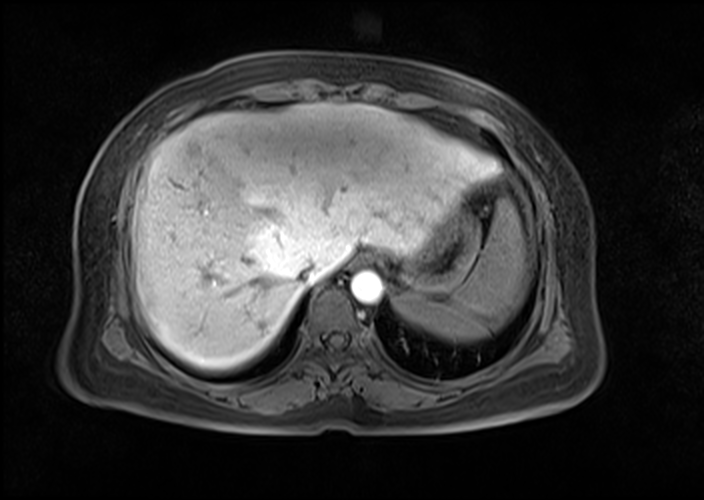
Preoperative liver MRI, hepatobiliary phase (gadoxetate), transverse slice.
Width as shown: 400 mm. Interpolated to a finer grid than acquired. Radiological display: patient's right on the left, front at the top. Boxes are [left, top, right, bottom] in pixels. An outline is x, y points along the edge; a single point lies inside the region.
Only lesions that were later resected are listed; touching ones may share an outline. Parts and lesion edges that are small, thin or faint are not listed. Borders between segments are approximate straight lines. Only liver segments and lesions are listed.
Segment 1 is seen at (333, 254). Segment 2: (396, 178). Segment 4 lies at (291, 156). Segment 7: (217, 326). Segment 8: (198, 219). The hepatic lesion lies at [186, 144, 199, 155], located in segment 8, 8 mm across on this slice.